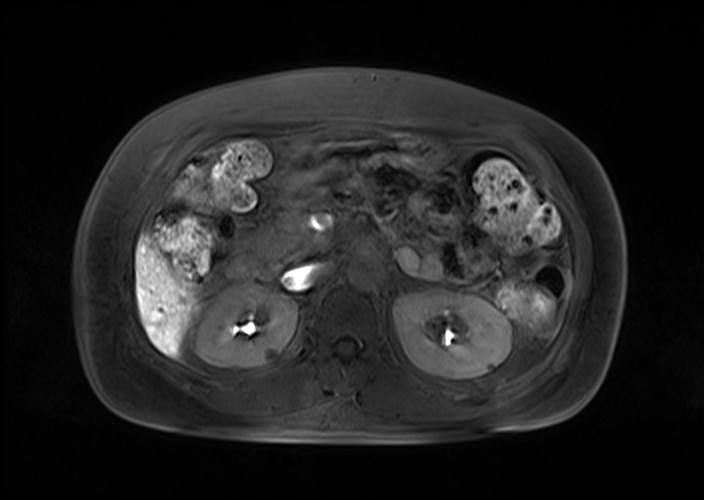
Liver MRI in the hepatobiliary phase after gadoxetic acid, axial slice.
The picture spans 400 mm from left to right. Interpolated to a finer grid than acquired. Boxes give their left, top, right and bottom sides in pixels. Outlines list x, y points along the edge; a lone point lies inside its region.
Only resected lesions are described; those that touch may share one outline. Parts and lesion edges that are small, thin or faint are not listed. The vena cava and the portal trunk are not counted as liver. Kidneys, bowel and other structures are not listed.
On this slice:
- Liver: outline (144, 234) (149, 236) (165, 265) (189, 294) (189, 325) (181, 342) (181, 359) (160, 353) (140, 325) (134, 288) (136, 244)
- Right paraspinal muscle group (erector spinae): (298, 387)
- Left paraspinal muscle group (erector spinae): (390, 394)
No resected lesion lies on this slice.